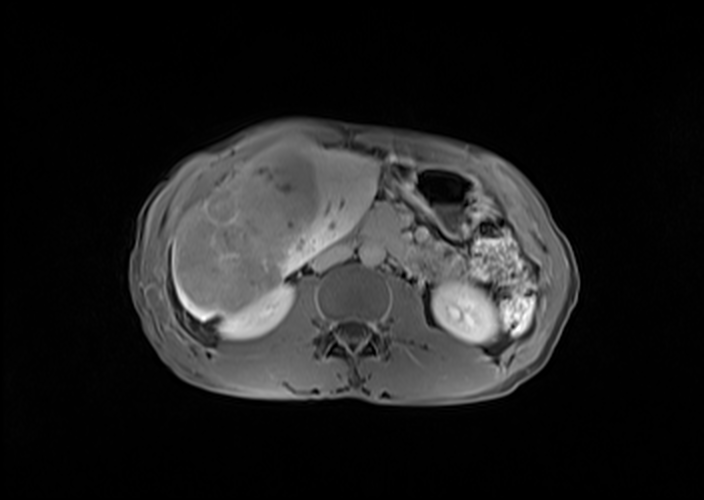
Preoperative liver MRI, hepatobiliary phase (gadoxetate), transverse slice.
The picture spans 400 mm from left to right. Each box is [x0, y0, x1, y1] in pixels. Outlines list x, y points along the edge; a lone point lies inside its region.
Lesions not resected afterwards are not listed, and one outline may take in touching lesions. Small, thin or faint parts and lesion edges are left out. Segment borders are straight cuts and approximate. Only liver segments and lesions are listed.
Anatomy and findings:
- Segment IV: outline 288,134 309,138 332,150 367,154 381,160 375,191 363,215 357,225 331,247 262,153 266,146
- Segment V: outline 258,152 265,156 323,236 329,246 327,249 302,261 204,195
- Segment VI: outline 200,196 205,196 301,260 305,267 290,273 271,291 237,313 214,313 205,321 192,317 182,307 176,284 172,281 172,242 184,212
- Focal liver lesion: outline 282,146 305,150 317,158 325,194 323,215 313,231 287,254 279,279 269,289 229,309 196,305 180,285 176,259 178,232 188,212 220,182 247,168 260,152; located in segments IV, V and VI; measuring 108 mm on this slice